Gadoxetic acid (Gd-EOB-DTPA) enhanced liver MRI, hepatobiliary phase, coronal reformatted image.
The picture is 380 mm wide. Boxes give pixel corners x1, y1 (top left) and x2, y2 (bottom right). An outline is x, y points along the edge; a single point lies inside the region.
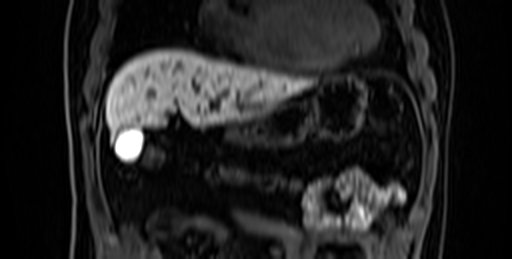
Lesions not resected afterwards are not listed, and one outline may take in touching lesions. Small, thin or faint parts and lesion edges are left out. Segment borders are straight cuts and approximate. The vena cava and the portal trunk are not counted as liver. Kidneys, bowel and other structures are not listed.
The liver occupies x1=106 y1=49 x2=311 y2=133.
No resected lesion lies on this slice.